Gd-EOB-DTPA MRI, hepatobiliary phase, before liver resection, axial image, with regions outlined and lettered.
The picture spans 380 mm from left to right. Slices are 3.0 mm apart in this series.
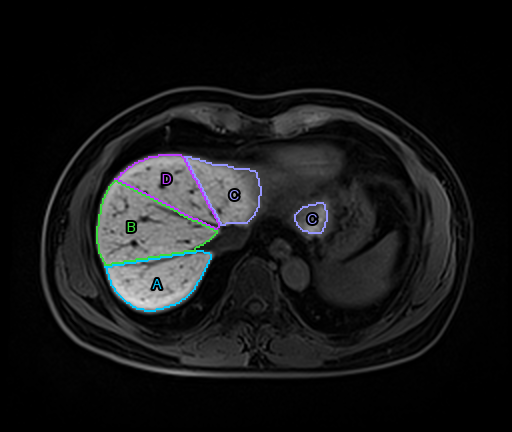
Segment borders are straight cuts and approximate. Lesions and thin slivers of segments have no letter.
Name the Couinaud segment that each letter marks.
A: segment VII
B: segment VIII
C: segment II
D: segment IV